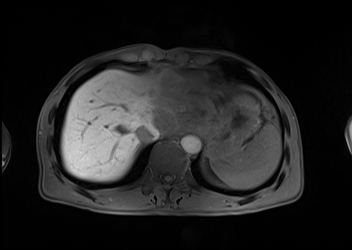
Liver MRI in the hepatobiliary phase after gadoxetic acid, axial slice.
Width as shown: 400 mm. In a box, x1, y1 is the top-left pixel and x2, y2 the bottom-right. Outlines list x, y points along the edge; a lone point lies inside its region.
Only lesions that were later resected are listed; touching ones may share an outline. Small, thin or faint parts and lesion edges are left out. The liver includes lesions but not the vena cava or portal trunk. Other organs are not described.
The liver lies at x1=62 y1=68 x2=214 y2=181. The spleen occupies x1=211 y1=125 x2=279 y2=186. The hepatic lesion occupies x1=149 y1=71 x2=212 y2=134, measuring 76 mm on this slice, darker than the surrounding parenchyma.